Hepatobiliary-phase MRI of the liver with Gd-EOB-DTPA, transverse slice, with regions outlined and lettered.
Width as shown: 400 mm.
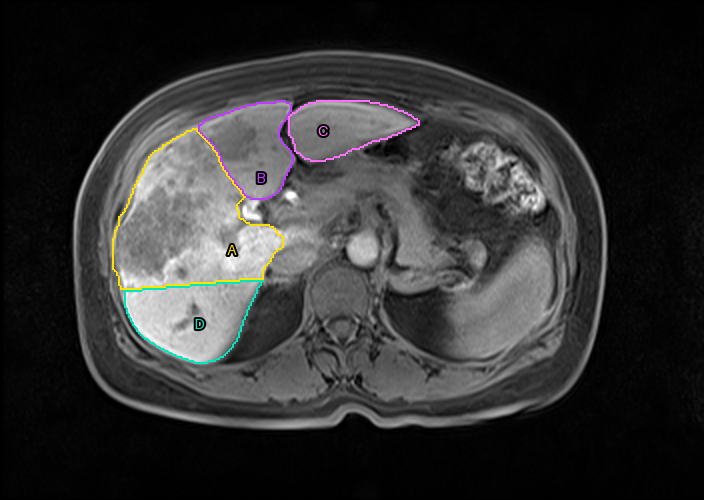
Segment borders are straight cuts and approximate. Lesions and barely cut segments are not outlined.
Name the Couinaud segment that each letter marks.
A: S5
B: S4
C: S3
D: S6